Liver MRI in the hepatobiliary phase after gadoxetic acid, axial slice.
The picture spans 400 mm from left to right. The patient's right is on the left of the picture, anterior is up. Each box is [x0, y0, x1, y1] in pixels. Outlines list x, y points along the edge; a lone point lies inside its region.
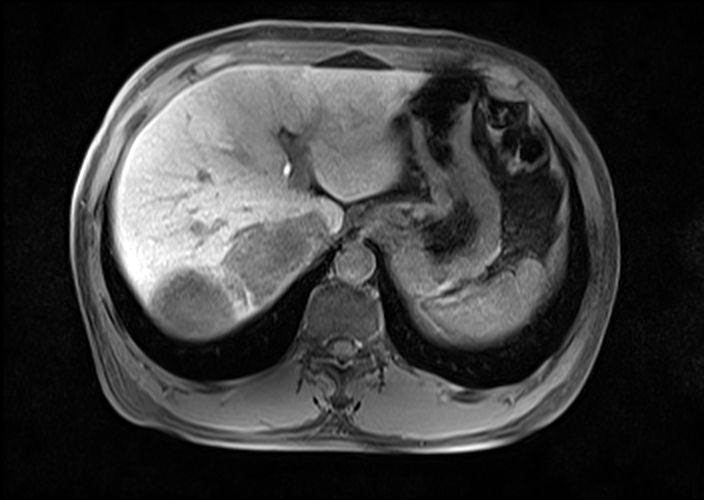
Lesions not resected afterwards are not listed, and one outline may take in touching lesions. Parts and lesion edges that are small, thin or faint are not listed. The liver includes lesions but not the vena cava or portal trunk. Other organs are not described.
Liver: outline 248,64 403,70 429,77 403,98 387,122 397,152 393,181 351,201 336,199 343,210 337,233 328,233 315,213 296,215 294,220 309,220 314,240 323,240 303,271 227,331 188,339 166,331 128,279 114,233 116,190 134,140 180,92 220,70. The spleen is seen at outline 524,260 543,266 547,274 547,287 531,304 525,319 481,337 462,335 438,321 438,308 477,298 502,276 515,274. The liver lesion occupies outline 294,220 309,220 313,253 303,271 290,275 277,293 257,307 246,305 209,339 174,335 158,323 150,290 172,266 201,264 217,284 226,275 224,258 240,238, 104 mm across on this slice, hypointense to the surrounding liver.